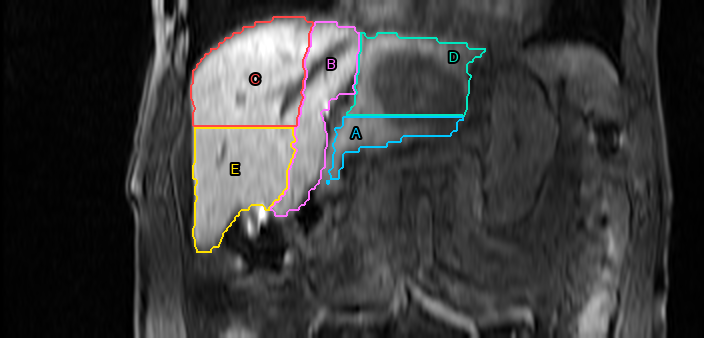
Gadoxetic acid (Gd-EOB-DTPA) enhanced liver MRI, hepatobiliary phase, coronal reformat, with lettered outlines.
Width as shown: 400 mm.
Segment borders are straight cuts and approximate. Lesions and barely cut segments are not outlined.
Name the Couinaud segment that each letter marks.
A: segment III
B: segment IV
C: segment VIII
D: segment II
E: segment V